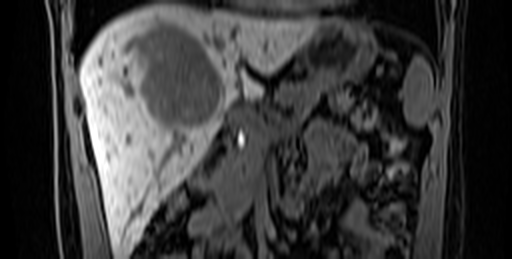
Liver MRI in the hepatobiliary phase after gadoxetic acid, coronal reconstruction from the axial series.
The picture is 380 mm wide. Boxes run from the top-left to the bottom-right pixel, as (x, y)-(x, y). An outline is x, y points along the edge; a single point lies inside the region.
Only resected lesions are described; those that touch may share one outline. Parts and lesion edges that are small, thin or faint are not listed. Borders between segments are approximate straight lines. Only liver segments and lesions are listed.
Segment I (caudate lobe): outline (228, 61) (237, 61) (239, 67) (245, 69) (261, 86) (263, 91) (260, 96) (245, 96) (241, 92) (234, 100) (226, 99) (220, 74). Segment II (left lateral section, superior): (240, 16)-(331, 60). Segment III (left lateral section, inferior) occupies (248, 61)-(283, 72). Segment IV (left medial section) is seen at outline (212, 8) (232, 8) (236, 16) (243, 16) (245, 25) (241, 41) (245, 55) (240, 56) (238, 60) (228, 60) (222, 68) (214, 39) (216, 25) (212, 19). Segment V (right anterior section, inferior) lies at (88, 109)-(221, 258). Segment VIII (right anterior section, superior) lies at (80, 0)-(223, 108). The focal liver lesion lies at (136, 36)-(221, 128), lying in segment VIII with extension into segment V, 80 mm across on this slice, darker than the surrounding parenchyma.